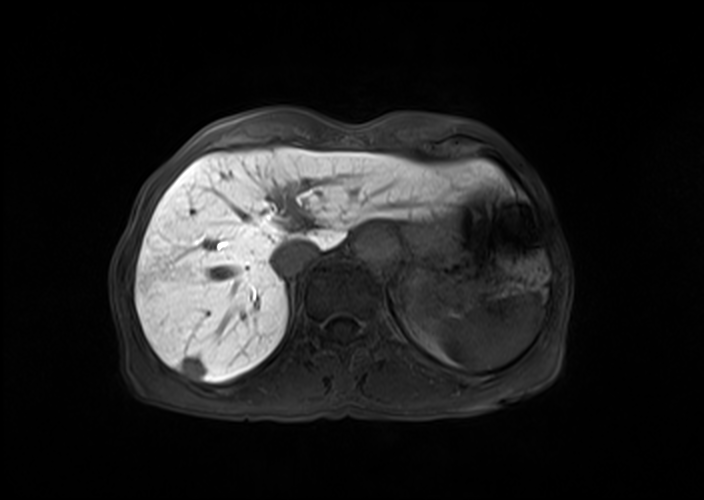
Liver MRI in the hepatobiliary phase after gadoxetic acid, axial image.
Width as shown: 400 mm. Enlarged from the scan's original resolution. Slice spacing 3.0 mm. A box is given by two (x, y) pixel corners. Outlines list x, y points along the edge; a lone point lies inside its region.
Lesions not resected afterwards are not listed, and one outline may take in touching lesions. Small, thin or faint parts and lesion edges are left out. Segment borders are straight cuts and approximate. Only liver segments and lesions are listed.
Couinaud segment I: (326, 239). Couinaud segment II lies at (339, 188). Couinaud segment IV lies at (265, 184). Couinaud segment VII: (217, 328). Couinaud segment VIII: (191, 233). The liver lesion is seen at (178, 356)-(207, 377), located in Couinaud segment VII, longest diameter 17 mm here, darker than the surrounding parenchyma.